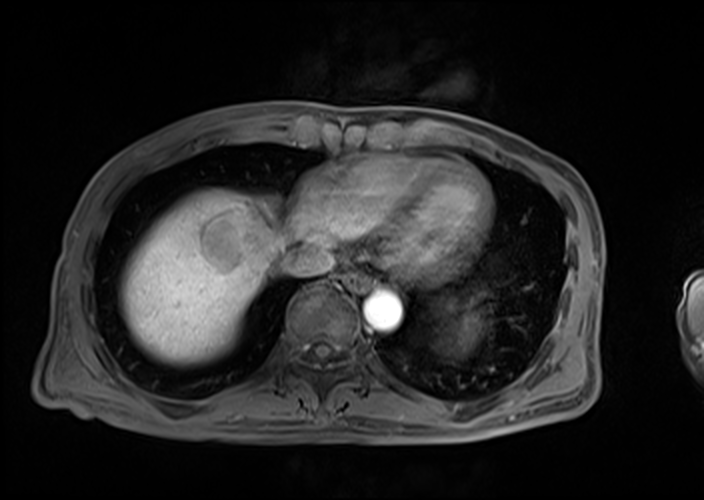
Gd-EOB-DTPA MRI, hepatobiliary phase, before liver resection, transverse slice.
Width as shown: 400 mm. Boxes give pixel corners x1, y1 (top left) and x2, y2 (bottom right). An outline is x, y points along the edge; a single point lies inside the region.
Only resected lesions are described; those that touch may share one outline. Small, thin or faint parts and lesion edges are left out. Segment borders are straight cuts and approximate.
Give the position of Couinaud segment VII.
Outline 258,280 253,295 229,328 229,337 211,351 191,359 166,357 144,345 134,331 138,324.
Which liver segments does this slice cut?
Couinaud segments IV, VII and VIII.
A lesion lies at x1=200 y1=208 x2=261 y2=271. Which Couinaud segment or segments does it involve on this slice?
Couinaud segment VIII, partly also Couinaud segment IV.
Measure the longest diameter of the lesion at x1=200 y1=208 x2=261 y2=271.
About 37 mm.
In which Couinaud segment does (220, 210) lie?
Couinaud segment IV.
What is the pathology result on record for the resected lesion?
Hepatocellular carcinoma.